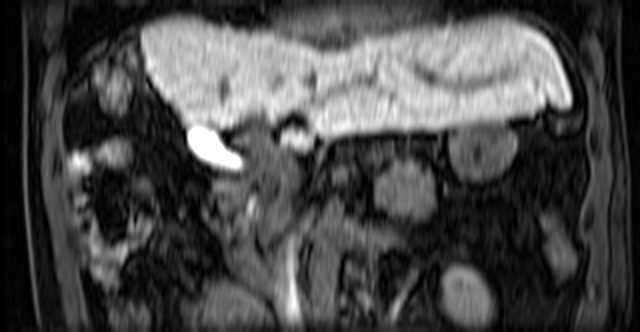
Gd-EOB-DTPA MRI, hepatobiliary phase, before liver resection, coronal reformat.
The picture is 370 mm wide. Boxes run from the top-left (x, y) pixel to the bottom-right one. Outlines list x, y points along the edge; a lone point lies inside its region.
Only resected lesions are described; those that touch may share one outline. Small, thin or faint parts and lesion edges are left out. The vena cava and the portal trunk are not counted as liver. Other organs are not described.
The liver is seen at outline 164,16 264,31 315,52 346,52 395,31 442,31 476,16 517,16 549,42 569,102 557,108 542,98 540,108 526,113 438,129 317,134 301,155 282,143 285,130 310,128 310,115 300,108 247,113 230,129 188,123 160,92 142,50 144,27.
This slice passes through no resected lesion.